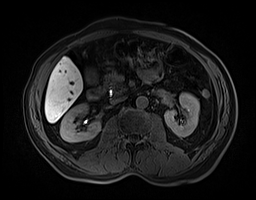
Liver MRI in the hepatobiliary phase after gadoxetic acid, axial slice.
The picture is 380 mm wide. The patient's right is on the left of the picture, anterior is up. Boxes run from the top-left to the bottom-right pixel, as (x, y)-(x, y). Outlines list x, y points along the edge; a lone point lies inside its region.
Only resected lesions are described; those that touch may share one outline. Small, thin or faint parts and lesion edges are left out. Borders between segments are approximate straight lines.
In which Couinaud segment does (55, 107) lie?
Segment 6.
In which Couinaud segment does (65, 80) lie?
Segment 5.
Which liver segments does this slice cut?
Segments 5 and 6.